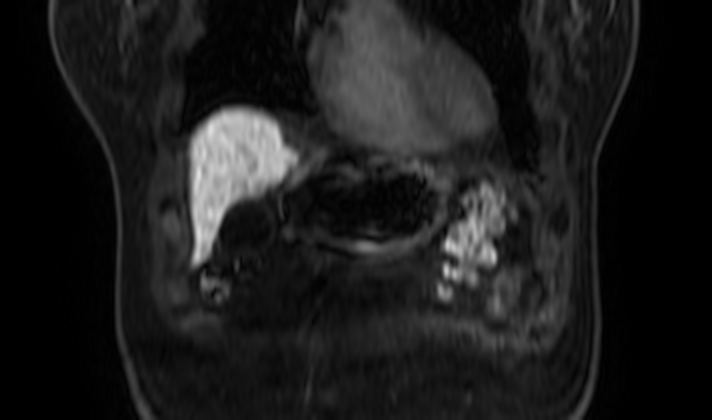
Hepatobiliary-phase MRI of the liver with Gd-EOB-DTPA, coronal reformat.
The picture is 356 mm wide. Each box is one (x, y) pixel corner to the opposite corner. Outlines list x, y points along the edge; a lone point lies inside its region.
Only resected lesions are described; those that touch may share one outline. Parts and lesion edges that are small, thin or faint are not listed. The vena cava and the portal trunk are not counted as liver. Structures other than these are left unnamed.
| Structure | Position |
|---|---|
| liver | outline 235,108 258,112 272,120 295,158 276,183 256,195 233,199 227,205 209,250 197,259 192,214 196,182 192,162 194,141 215,116 |
No resected lesion lies on this slice.